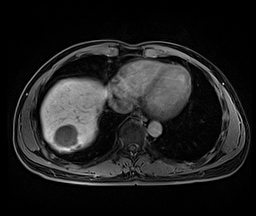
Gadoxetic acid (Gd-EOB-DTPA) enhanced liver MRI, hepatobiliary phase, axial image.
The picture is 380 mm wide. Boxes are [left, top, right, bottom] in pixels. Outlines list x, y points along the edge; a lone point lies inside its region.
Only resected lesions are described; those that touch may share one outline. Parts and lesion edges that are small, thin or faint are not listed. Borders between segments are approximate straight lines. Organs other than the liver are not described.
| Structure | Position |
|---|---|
| segment IV | (93, 87) |
| segment VII | (81, 134) |
| segment VIII | (65, 105) |
| lesion | [54, 124, 78, 147]; in segment VII; longest diameter 41 mm here; hypointense relative to the liver |